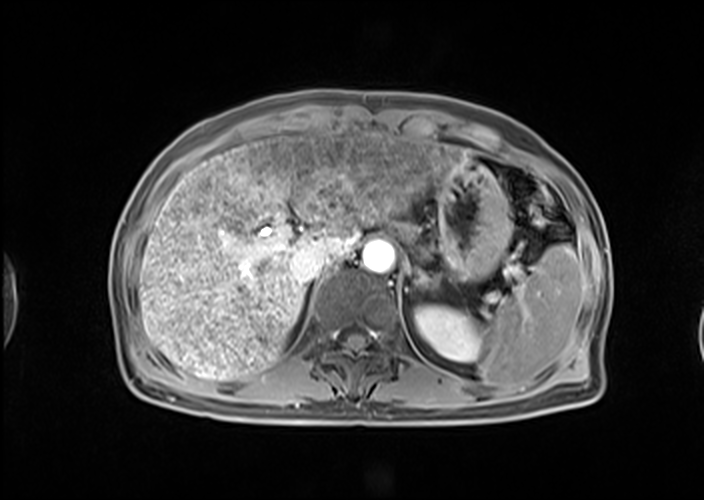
Gadoxetic acid (Gd-EOB-DTPA) enhanced liver MRI, hepatobiliary phase, transverse slice.
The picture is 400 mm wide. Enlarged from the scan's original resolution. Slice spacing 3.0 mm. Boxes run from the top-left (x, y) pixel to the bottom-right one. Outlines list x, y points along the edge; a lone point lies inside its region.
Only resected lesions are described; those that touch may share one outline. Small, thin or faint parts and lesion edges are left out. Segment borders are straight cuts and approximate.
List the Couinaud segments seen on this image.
S1, S3, S4, S5 and S6.
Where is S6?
Outline 284,282 293,282 293,287 303,296 301,311 275,361 255,373 233,379 204,379 192,375 176,365 144,331 142,308.
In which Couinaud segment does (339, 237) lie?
S1.
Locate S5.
Outline 170,196 195,206 233,226 236,232 254,242 285,256 291,281 142,307 142,258.